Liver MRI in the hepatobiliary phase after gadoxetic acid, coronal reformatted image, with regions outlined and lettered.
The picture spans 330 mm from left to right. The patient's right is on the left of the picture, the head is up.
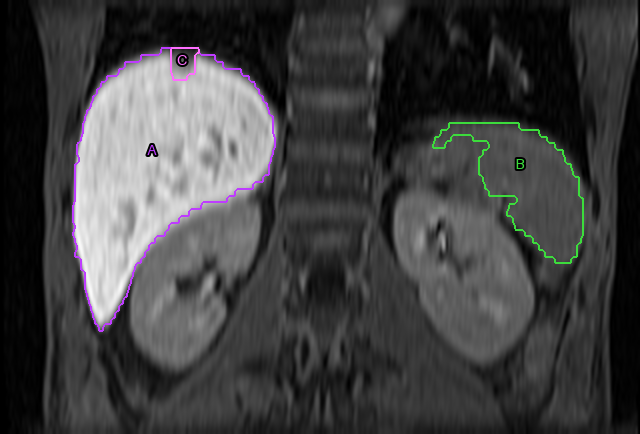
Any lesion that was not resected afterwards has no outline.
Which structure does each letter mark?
A: liver
B: spleen
C: liver lesion (later resected)